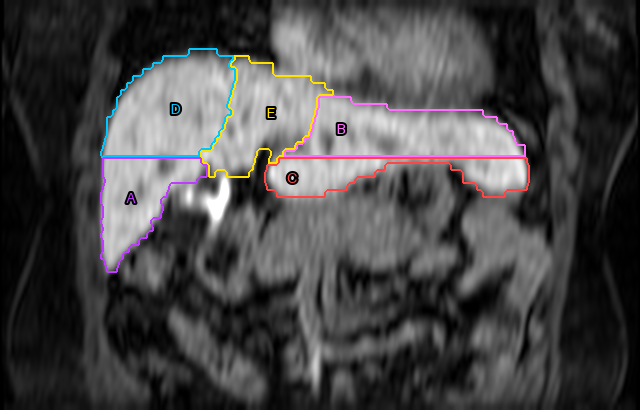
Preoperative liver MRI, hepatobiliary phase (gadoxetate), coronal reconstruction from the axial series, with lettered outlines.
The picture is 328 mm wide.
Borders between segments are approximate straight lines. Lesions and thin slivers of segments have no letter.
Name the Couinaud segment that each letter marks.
A: Couinaud segment V
B: Couinaud segment II
C: Couinaud segment III
D: Couinaud segment VIII
E: Couinaud segment IV